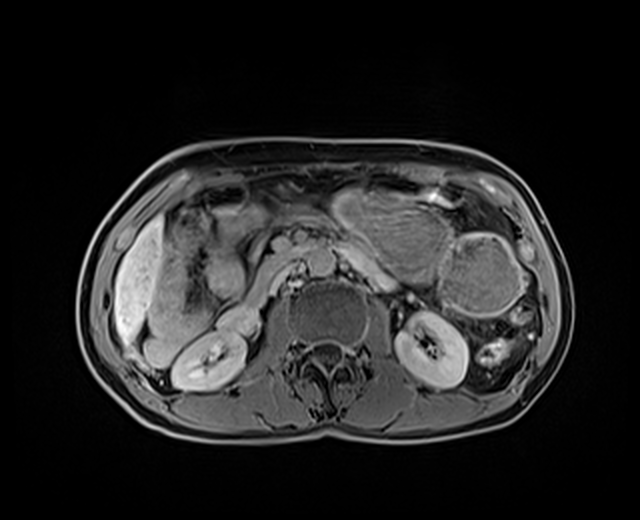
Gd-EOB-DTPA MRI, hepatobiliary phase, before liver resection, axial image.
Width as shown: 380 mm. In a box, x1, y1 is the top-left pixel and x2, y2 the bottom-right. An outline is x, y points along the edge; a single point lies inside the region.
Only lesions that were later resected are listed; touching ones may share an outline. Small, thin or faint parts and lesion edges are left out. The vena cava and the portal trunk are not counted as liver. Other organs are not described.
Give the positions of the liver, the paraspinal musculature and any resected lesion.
The liver lies at outline 158,212 163,214 163,229 153,299 141,333 131,347 126,347 118,337 114,315 116,278 132,244. The right paraspinal musculature is seen at outline 274,374 281,374 290,388 300,380 317,386 321,405 319,411 313,412 315,421 305,429 297,425 269,423 251,429 214,429 186,421 172,409 172,404 184,396 237,396 246,384. Left paraspinal musculature: outline 372,378 387,378 409,386 420,398 461,394 471,398 477,409 463,421 397,431 390,431 387,425 362,427 346,423 344,412 334,403 334,390 342,384 357,386.